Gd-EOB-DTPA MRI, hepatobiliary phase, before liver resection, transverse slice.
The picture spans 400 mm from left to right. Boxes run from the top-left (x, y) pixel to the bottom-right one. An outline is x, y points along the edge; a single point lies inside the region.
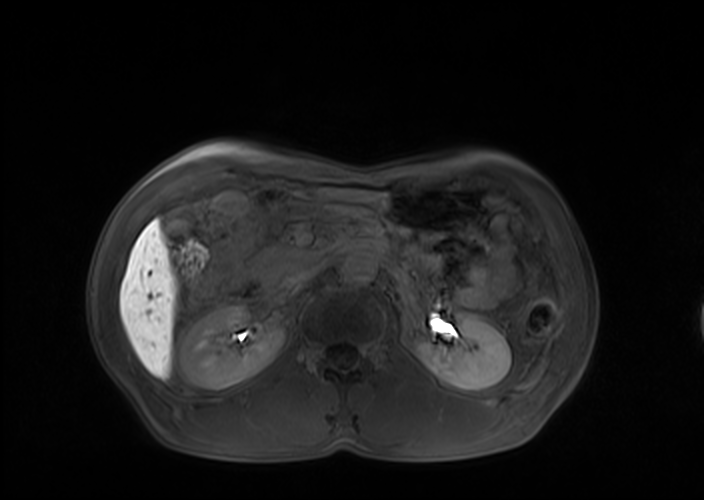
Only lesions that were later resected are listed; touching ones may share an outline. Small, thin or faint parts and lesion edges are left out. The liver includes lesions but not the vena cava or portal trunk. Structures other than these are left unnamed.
{"liver": "(120, 220) to (175, 377)", "right paraspinal muscle group (erector spinae)": "(293, 414)", "left paraspinal muscle group (erector spinae)": "(350, 374) to (499, 447)"}
No resected lesion lies on this slice.